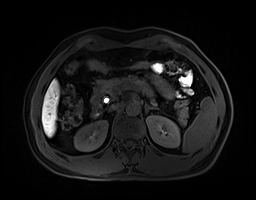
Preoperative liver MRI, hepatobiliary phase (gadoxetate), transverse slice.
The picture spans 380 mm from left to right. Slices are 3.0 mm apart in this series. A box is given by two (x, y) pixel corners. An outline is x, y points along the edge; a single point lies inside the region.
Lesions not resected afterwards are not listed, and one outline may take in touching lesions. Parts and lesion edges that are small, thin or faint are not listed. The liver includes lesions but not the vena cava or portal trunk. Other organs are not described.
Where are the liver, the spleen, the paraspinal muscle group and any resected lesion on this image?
Liver: outline (53, 80) (55, 80) (57, 82) (58, 95) (55, 107) (54, 130) (53, 133) (49, 136) (44, 129) (42, 121) (42, 109) (46, 92). The spleen occupies outline (207, 98) (209, 98) (214, 104) (215, 110) (215, 120) (211, 135) (209, 139) (197, 149) (188, 152) (184, 151) (182, 146) (185, 133) (194, 123) (201, 110) (202, 102). The right paraspinal muscle group is seen at outline (110, 152) (115, 153) (118, 158) (120, 158) (122, 154) (128, 154) (130, 160) (128, 163) (126, 164) (125, 162) (123, 164) (123, 169) (109, 173) (81, 171) (71, 165) (71, 161) (73, 160) (94, 160). The left paraspinal muscle group lies at outline (149, 152) (154, 152) (169, 160) (189, 159) (189, 161) (182, 168) (171, 172) (144, 172) (139, 169) (140, 164) (136, 163) (134, 161) (134, 156) (136, 154) (141, 154) (142, 157) (147, 157).
No lesion that was later resected is cut by this slice.